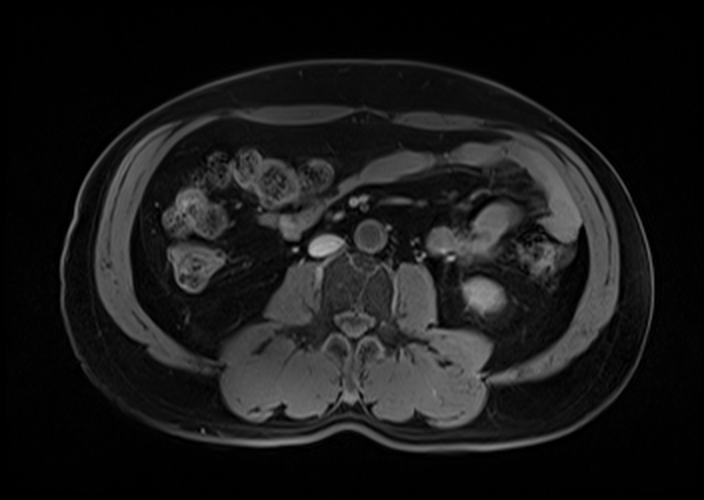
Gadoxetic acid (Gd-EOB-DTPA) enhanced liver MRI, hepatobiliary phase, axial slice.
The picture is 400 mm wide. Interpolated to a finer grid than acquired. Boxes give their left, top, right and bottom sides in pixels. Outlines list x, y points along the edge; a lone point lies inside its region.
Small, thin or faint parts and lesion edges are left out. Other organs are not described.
Right paraspinal muscle group (erector spinae): outline (278, 332) (293, 338) (296, 348) (315, 348) (333, 360) (333, 395) (315, 413) (296, 415) (285, 401) (278, 401) (271, 406) (267, 417) (252, 419) (240, 415) (224, 395) (220, 368) (236, 358) (255, 354). The left paraspinal muscle group (erector spinae) lies at outline (410, 344) (433, 352) (440, 360) (479, 382) (481, 401) (465, 425) (436, 427) (421, 409) (416, 409) (405, 419) (380, 419) (372, 411) (372, 404) (364, 399) (366, 364) (372, 356) (381, 358) (398, 350) (407, 354).